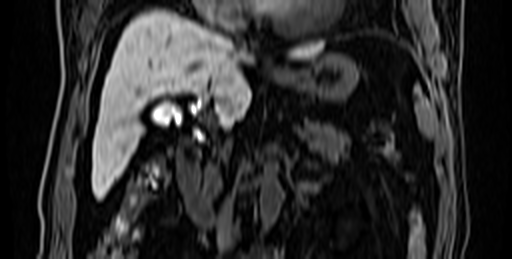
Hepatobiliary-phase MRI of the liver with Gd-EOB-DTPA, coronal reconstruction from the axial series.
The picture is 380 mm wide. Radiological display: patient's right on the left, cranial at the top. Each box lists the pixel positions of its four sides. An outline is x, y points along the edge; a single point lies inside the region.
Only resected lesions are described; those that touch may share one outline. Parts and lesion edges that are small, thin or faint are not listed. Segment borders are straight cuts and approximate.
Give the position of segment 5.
Outline (100, 113) (136, 113) (133, 124) (144, 125) (145, 128) (141, 130) (137, 148) (133, 150) (123, 172) (115, 179) (101, 201) (98, 201) (92, 189) (90, 167).
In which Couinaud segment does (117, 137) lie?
Segment 5.
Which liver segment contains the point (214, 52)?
Segment 4.
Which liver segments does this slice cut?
Segments 1, 2, 4, 5 and 8.
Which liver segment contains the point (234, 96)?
Segment 1.
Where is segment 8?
Outline (143, 8) (170, 8) (187, 17) (189, 39) (197, 49) (191, 75) (201, 92) (151, 96) (138, 113) (100, 112) (112, 53) (132, 17).